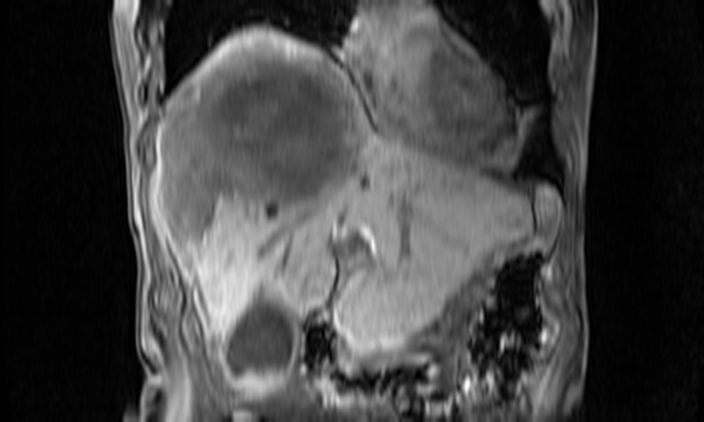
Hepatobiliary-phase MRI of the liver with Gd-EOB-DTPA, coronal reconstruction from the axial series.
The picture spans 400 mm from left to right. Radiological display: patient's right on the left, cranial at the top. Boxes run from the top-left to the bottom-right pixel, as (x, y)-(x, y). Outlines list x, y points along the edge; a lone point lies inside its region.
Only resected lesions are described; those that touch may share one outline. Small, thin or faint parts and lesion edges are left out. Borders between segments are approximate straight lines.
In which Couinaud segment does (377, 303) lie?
Segment 3.
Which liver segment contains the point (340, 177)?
Segment 4.
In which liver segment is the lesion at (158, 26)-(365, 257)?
Segment 8, partly also segment 4.
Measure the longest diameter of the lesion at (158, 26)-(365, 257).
About 141 mm.
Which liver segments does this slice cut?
Segments 2, 3, 4, 5 and 8.